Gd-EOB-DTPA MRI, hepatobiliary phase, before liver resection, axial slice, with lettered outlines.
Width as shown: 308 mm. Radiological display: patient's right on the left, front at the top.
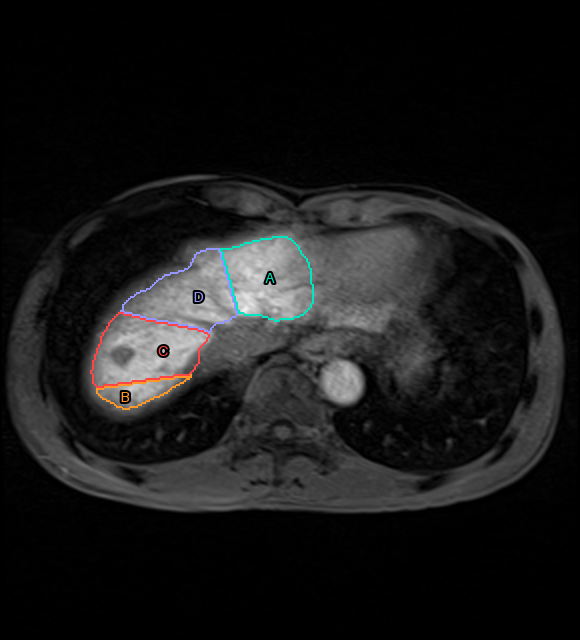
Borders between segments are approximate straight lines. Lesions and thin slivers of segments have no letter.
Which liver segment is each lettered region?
A: segment II
B: segment VII
C: segment VIII
D: segment IV